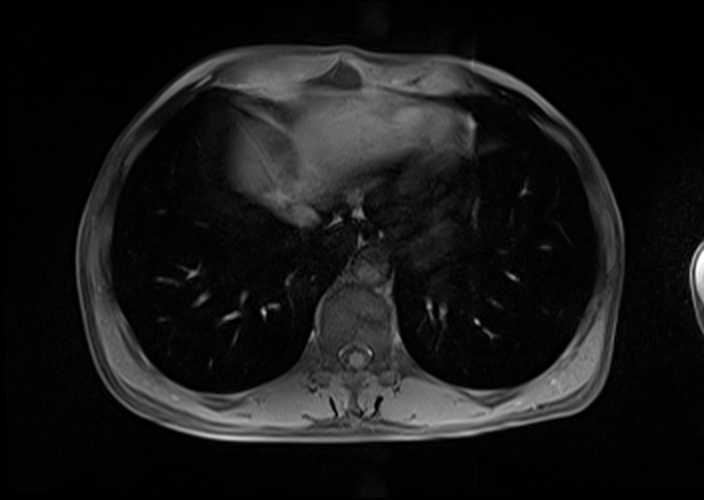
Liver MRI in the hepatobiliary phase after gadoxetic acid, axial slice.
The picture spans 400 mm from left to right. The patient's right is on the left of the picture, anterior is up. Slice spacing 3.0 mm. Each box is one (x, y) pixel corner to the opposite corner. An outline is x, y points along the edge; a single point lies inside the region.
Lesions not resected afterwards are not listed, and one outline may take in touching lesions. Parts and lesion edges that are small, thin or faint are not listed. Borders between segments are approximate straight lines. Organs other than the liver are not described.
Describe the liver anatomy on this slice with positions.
Segment VIII is seen at (253, 174).
No lesion that was later resected is cut by this slice.